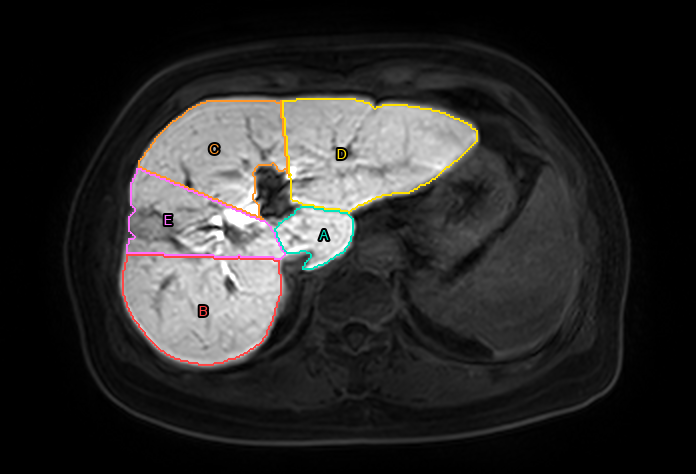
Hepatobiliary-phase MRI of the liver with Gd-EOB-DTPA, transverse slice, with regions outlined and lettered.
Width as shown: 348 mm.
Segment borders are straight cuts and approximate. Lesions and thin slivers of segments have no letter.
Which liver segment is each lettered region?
A: segment I (caudate lobe)
B: segment VI (right posterior section, inferior)
C: segment IV (left medial section)
D: segment III (left lateral section, inferior)
E: segment V (right anterior section, inferior)